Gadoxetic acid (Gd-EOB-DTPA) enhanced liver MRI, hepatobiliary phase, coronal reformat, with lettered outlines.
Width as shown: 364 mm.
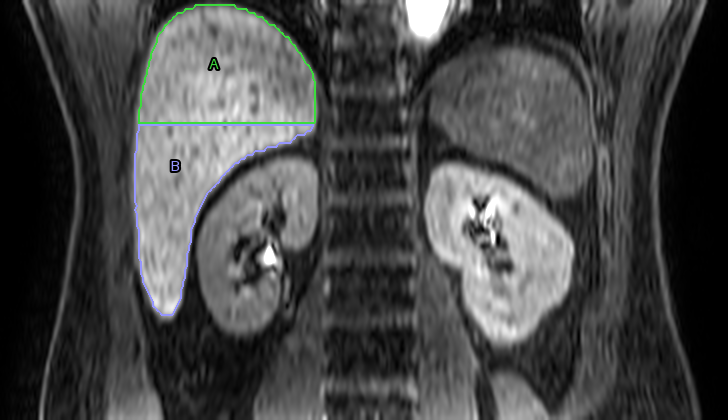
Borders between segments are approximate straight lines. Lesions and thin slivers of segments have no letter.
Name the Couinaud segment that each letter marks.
A: segment VII
B: segment VI